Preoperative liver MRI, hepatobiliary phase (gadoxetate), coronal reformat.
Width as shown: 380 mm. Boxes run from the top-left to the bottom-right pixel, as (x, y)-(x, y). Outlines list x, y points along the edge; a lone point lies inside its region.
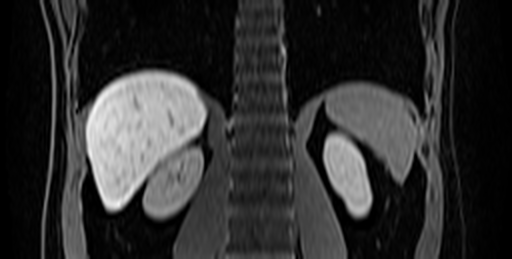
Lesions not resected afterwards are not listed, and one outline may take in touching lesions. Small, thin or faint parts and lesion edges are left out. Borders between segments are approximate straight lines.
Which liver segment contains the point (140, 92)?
Segment 7.
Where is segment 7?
Outline (131, 73) (174, 73) (177, 77) (182, 77) (197, 90) (205, 112) (92, 112) (94, 102) (102, 90) (113, 81) (128, 77).
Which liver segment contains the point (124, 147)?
Segment 6.
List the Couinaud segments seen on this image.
Segments 6 and 7.